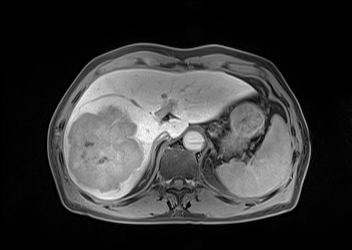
Gd-EOB-DTPA MRI, hepatobiliary phase, before liver resection, axial image.
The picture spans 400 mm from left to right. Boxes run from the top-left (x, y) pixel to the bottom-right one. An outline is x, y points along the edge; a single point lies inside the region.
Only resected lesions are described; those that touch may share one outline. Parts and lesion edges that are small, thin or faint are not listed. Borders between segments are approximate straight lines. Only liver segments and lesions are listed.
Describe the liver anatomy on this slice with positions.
S1 is seen at (174, 127). S2 lies at (198, 96). S4: (150, 89). S7 lies at (110, 176). S8 is seen at (105, 120). Lesion: (66, 107) to (143, 193), lying in S7 and S8, measuring 101 mm on this slice.